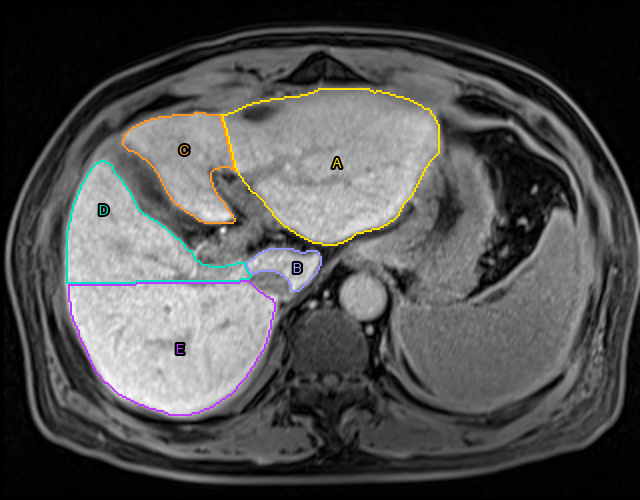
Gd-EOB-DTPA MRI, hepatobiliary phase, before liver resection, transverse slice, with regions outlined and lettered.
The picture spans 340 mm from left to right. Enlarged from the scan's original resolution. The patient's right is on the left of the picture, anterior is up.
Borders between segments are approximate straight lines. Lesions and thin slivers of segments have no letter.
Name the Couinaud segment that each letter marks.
A: segment III (left lateral section, inferior)
B: segment I (caudate lobe)
C: segment IV (left medial section)
D: segment V (right anterior section, inferior)
E: segment VI (right posterior section, inferior)